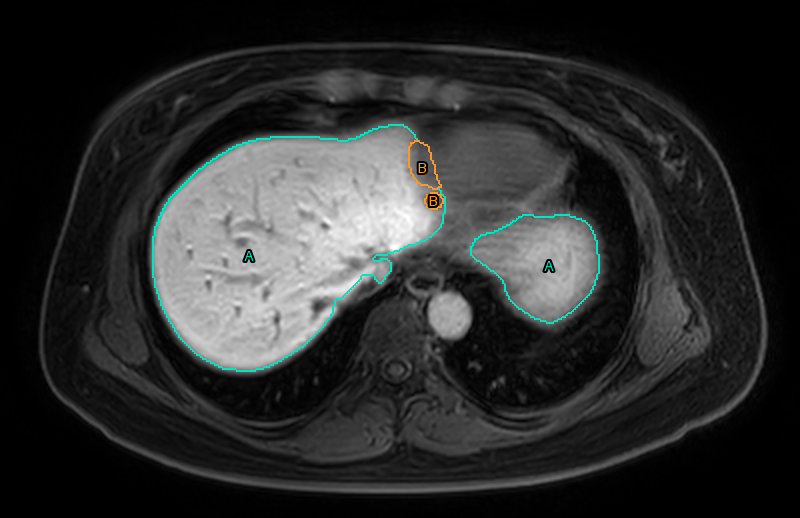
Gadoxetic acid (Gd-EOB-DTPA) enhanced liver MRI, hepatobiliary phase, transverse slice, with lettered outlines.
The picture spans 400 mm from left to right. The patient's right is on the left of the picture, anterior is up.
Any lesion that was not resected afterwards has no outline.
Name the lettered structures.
A: liver
B: hepatic lesion (later resected)